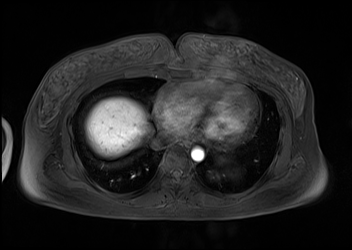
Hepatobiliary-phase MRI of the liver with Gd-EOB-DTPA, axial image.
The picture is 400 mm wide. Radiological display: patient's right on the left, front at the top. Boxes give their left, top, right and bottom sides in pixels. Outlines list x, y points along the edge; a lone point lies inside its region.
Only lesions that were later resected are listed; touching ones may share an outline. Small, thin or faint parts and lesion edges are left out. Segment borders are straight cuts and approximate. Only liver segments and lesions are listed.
S4 occupies outline (115, 97) (128, 97) (138, 101) (145, 110) (147, 115) (145, 118) (145, 122) (140, 122) (115, 98). S7 lies at outline (130, 146) (137, 146) (134, 149) (124, 154) (122, 154) (119, 156) (115, 156) (114, 157) (102, 156) (97, 153) (93, 149) (92, 149) (94, 148) (111, 148) (112, 147) (129, 147). S8 lies at outline (109, 98) (114, 98) (133, 117) (140, 123) (142, 123) (145, 134) (140, 145) (90, 147) (84, 129) (86, 117) (96, 104).
This slice passes through no resected lesion.